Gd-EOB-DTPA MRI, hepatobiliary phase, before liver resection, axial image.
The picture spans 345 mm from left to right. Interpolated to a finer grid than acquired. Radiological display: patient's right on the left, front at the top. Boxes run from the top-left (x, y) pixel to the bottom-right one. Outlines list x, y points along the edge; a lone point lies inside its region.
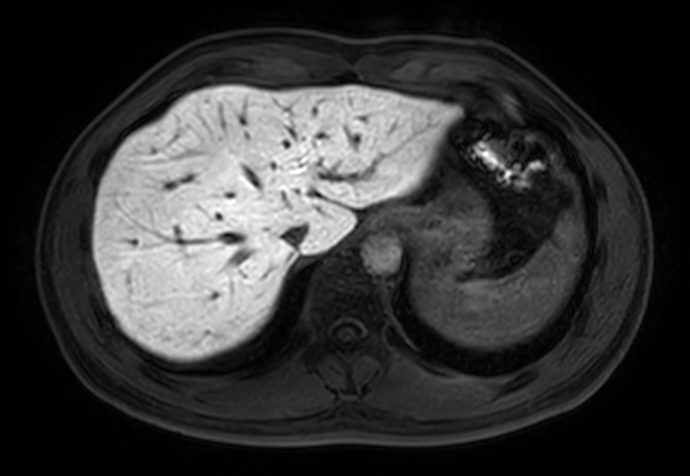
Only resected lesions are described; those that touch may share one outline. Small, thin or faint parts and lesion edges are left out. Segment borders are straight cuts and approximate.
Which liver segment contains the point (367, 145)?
S2.
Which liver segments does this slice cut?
S1, S2, S4, S7 and S8.